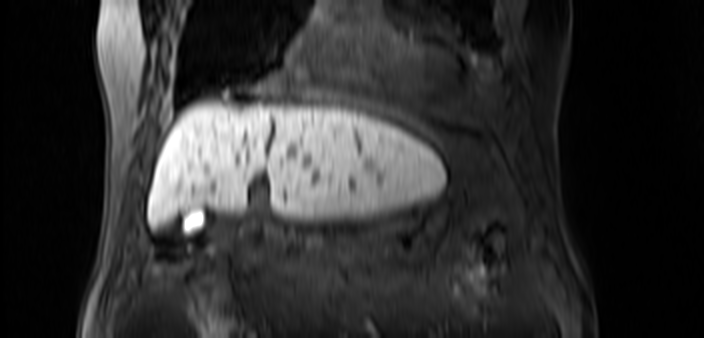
Gd-EOB-DTPA MRI, hepatobiliary phase, before liver resection, coronal reformatted image.
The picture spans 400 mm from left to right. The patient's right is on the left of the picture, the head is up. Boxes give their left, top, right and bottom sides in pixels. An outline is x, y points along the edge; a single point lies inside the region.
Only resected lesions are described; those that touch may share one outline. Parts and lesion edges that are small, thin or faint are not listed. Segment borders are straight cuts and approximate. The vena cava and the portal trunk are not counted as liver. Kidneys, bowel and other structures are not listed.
{"liver": "left=148, top=100, right=445, bottom=226"}
This slice passes through no resected lesion.